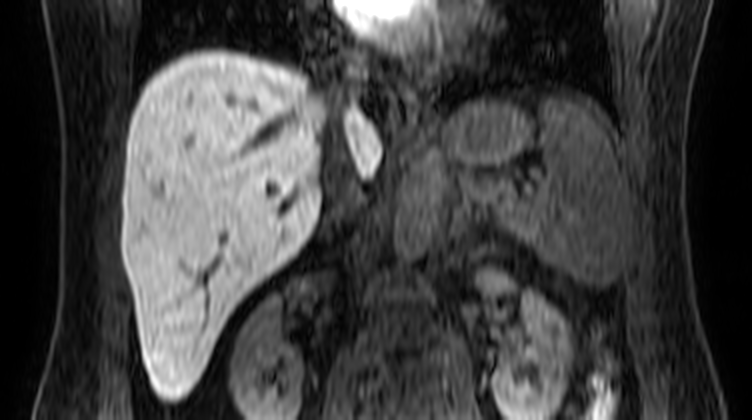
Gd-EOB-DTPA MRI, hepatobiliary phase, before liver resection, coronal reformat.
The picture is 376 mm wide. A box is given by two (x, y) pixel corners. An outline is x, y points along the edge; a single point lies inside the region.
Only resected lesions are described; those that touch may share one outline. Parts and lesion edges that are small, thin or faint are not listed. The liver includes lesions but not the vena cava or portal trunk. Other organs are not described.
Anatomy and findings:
- Liver: outline (195, 52) (248, 56) (292, 72) (305, 81) (323, 113) (319, 158) (313, 169) (319, 206) (315, 222) (297, 250) (233, 305) (193, 386) (178, 399) (165, 399) (158, 394) (144, 362) (134, 289) (122, 254) (126, 157) (134, 113) (150, 81) (177, 60) and outline (353, 104) (373, 125) (381, 145) (379, 162) (368, 179) (360, 174) (344, 134) (344, 113)
- Spleen: outline (553, 96) (581, 101) (601, 125) (617, 174) (623, 177) (629, 242) (619, 270) (606, 283) (591, 283) (546, 250) (547, 244) (558, 242) (554, 233) (560, 218) (554, 141) (546, 118) (546, 101)
No lesion that was later resected is cut by this slice.